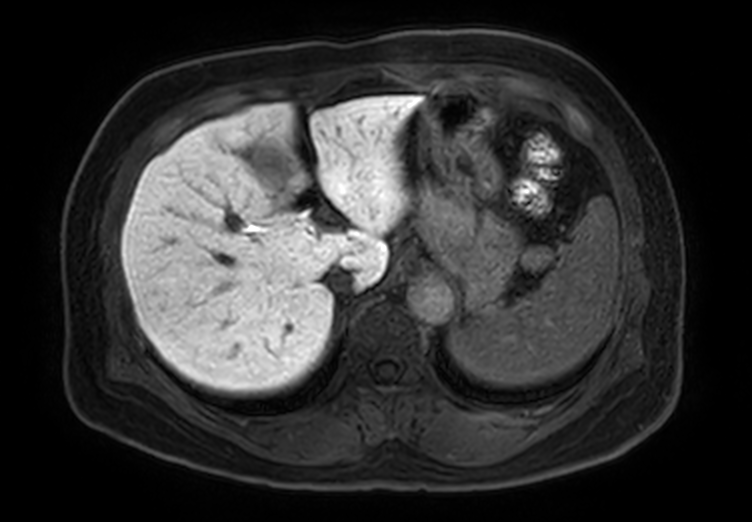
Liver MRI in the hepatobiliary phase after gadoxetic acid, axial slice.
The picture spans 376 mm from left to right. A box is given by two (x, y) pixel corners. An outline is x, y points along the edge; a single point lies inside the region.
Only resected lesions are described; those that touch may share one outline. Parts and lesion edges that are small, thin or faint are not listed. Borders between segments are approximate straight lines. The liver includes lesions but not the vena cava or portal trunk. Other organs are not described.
Liver: outline (372, 96) (419, 98) (393, 136) (403, 203) (379, 236) (387, 248) (381, 277) (358, 289) (343, 265) (323, 270) (317, 281) (331, 294) (327, 337) (315, 361) (283, 385) (224, 389) (182, 373) (144, 331) (122, 261) (124, 224) (146, 166) (208, 122) (287, 104) (305, 185) (275, 205) (318, 236) (345, 232) (356, 226) (322, 185) (310, 118). The spleen occupies outline (600, 198) (607, 200) (617, 228) (617, 261) (605, 327) (587, 351) (557, 373) (523, 381) (488, 379) (464, 367) (452, 351) (452, 334) (480, 318) (533, 304) (564, 263) (584, 208).